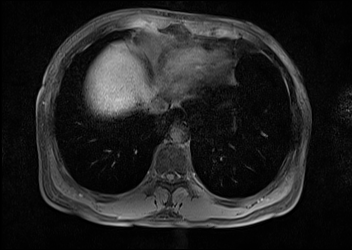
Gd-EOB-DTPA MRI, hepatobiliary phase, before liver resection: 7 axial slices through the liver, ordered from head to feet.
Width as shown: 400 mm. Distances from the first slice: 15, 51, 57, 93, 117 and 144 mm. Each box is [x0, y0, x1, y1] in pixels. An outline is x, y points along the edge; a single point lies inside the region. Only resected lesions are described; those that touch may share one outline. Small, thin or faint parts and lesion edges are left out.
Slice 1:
Cuts the liver.
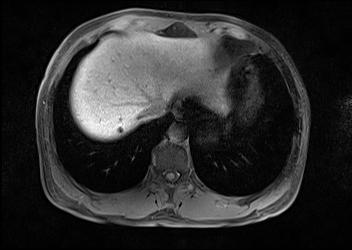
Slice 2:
Cuts the liver.
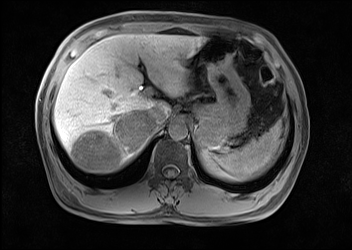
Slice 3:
Cuts the liver. Focal liver lesion at [71, 112, 157, 172], 107 mm across on this slice, darker than the surrounding parenchyma.
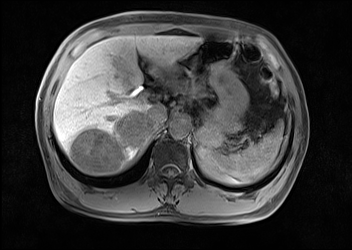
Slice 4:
Cuts the liver. Focal liver lesion at [70, 111, 156, 173], measuring 105 mm on this slice, darker than the surrounding parenchyma.
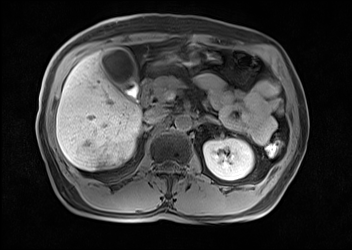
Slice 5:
Cuts the liver. Focal liver lesion at [84, 139, 91, 146] and [98, 162, 105, 168], longest diameter 10 mm here (largest piece), hypointense relative to the liver.
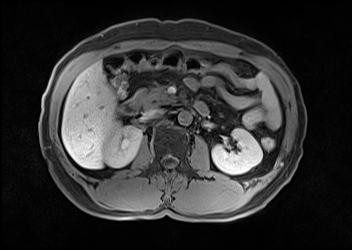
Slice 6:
Cuts the liver.
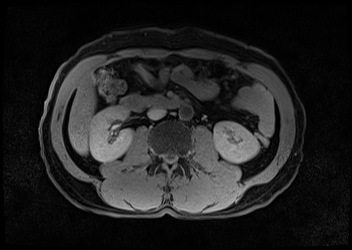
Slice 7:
Cuts the liver.
Overall: focal liver lesion, up to 107 mm across; later resected. Histology of the resected specimen: hepatocellular carcinoma.